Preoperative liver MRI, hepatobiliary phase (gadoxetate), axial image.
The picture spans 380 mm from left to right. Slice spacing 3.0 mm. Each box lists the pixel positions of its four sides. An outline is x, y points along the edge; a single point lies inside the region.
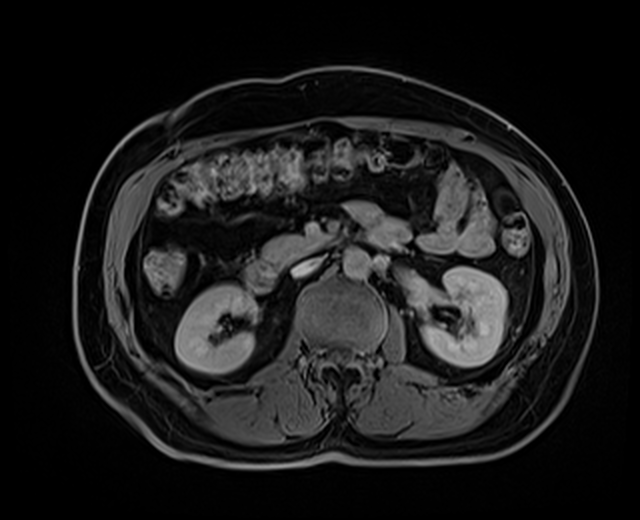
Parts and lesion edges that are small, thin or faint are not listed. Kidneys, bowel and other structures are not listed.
The right paraspinal musculature is seen at left=208, top=378, right=335, bottom=443. Left paraspinal musculature: left=348, top=378, right=473, bottom=437.